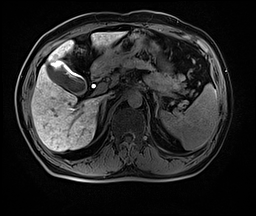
Hepatobiliary-phase MRI of the liver with Gd-EOB-DTPA, transverse slice.
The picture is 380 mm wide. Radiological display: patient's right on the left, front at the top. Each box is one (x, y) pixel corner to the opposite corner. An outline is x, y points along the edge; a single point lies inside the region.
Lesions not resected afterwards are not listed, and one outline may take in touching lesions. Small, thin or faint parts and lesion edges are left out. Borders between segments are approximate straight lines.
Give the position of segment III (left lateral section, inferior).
Outline 96,32 125,32 125,33 113,41 108,46 97,47 94,45 92,40 92,34.
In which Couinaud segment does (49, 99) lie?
Segment V (right anterior section, inferior).
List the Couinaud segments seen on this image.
Segments III, IV, V and VI.
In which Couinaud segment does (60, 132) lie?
Segment VI (right posterior section, inferior).
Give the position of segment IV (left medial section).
Outline 69,40 71,40 73,42 73,44 72,45 71,48 68,51 67,51 62,56 61,56 60,57 49,59 49,56 58,47 59,47 62,44 63,44 65,42 66,42.